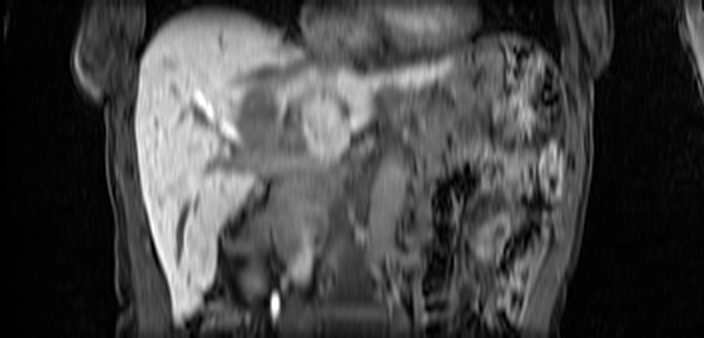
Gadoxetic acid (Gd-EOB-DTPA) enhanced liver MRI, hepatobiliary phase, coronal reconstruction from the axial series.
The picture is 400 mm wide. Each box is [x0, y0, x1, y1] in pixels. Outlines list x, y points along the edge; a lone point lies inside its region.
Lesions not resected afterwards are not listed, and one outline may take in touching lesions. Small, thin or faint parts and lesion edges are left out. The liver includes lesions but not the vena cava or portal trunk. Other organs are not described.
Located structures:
- Liver: outline 184,11 247,11 279,48 309,48 303,74 358,74 377,83 367,101 371,120 347,138 340,163 306,157 303,111 285,117 288,147 231,154 253,170 255,183 219,228 217,267 199,310 175,321 144,204 134,122 144,48 and point (439, 70)
- Liver lesion: [240, 90, 289, 152]; measuring 40 mm on this slice; hypointense relative to the liver